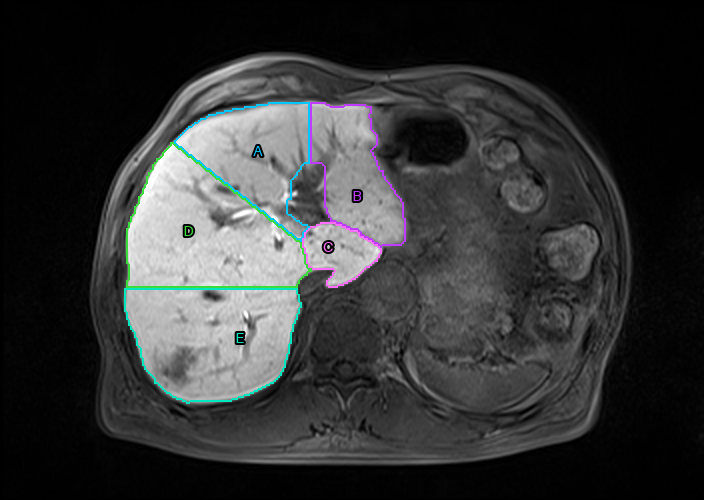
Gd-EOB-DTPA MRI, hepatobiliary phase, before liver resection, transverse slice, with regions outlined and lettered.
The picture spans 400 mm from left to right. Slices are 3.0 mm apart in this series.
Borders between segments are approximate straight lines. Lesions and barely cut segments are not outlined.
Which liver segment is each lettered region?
A: segment 4
B: segment 2
C: segment 1
D: segment 8
E: segment 7